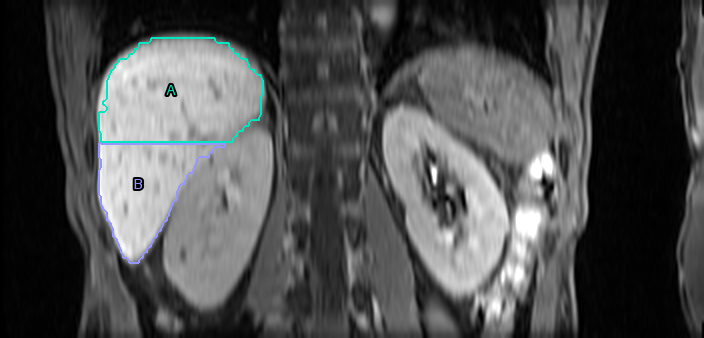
Gadoxetic acid (Gd-EOB-DTPA) enhanced liver MRI, hepatobiliary phase, coronal reformat, with lettered outlines.
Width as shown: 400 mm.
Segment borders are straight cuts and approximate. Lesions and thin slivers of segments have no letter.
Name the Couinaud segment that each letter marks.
A: segment VII
B: segment VI